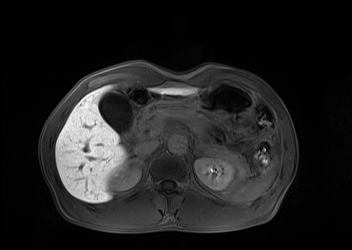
Hepatobiliary-phase MRI of the liver with Gd-EOB-DTPA, axial image.
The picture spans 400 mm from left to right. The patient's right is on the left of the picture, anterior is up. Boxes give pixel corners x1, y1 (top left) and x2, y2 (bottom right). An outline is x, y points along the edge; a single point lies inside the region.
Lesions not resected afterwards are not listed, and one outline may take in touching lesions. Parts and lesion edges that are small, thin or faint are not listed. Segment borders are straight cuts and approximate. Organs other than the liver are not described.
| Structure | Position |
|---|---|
| segment III | x1=152 y1=88 x2=193 y2=94 |
| segment IV | outline 106,86 107,86 108,88 105,91 104,91 99,96 99,97 97,96 93,92 94,91 95,91 100,88 105,87 |
| segment V | x1=56 y1=92 x2=123 y2=151 |
| segment VI | x1=55 y1=149 x2=124 y2=202 |
No resected lesion lies on this slice.